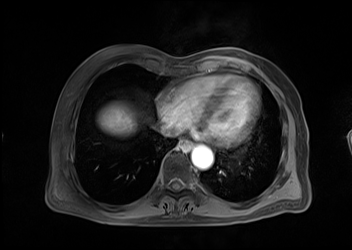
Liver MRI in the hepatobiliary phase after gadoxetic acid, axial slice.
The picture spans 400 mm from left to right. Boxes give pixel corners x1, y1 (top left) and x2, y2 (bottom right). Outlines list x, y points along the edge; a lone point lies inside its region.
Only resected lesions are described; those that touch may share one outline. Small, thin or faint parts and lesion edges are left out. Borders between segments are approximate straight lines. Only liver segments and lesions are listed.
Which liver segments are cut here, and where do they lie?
S8 occupies outline 114,100 129,103 137,110 137,128 135,133 130,137 115,137 102,131 97,125 96,115 98,110 104,104.
This slice passes through no resected lesion.